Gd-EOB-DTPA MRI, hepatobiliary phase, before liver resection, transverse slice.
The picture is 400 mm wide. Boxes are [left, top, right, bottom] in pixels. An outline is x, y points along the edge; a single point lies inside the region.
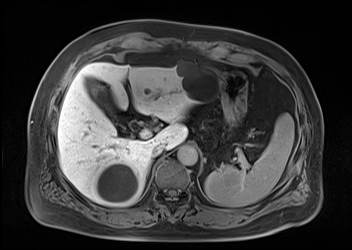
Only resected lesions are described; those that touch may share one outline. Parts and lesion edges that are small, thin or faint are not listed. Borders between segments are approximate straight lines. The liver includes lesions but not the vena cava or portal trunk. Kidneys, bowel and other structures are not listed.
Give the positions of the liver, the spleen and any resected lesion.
The liver is seen at outline 181,61 211,70 218,78 217,95 212,100 191,105 179,120 173,122 187,128 187,136 171,149 167,149 164,144 157,144 151,150 142,191 132,204 107,206 82,193 60,167 57,139 63,101 76,74 86,65 96,62 129,67 171,68. The spleen lies at outline 284,114 289,115 293,122 293,136 284,165 273,185 260,198 239,206 230,206 210,198 206,191 206,180 209,175 226,167 250,170 269,146 277,128 276,124. The hepatic lesion occupies outline 180,63 189,63 195,68 204,68 215,73 218,78 218,90 211,99 203,102 195,101 187,96 182,88 182,79 177,75 175,70 176,66, lying in segment III, 56 mm across on this slice, hypointense relative to the liver.